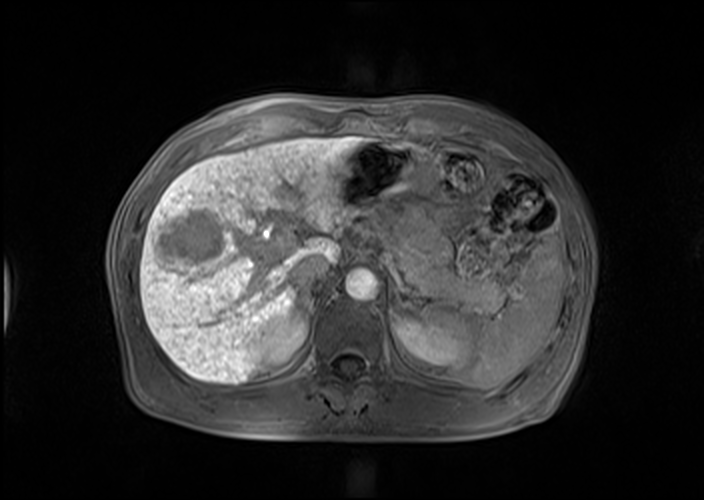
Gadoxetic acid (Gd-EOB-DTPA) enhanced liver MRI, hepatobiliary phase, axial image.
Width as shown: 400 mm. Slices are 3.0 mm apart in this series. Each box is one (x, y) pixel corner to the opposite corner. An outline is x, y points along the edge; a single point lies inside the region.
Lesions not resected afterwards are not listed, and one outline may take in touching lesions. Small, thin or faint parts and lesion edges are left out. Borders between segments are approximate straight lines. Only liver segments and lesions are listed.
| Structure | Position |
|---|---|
| S1 | outline 310,236 314,238 318,236 331,238 339,248 337,257 330,261 319,253 310,253 300,257 295,263 288,263 286,258 290,254 297,252 304,245 304,240 307,240 |
| S3 | outline 300,138 355,138 355,145 345,154 337,176 341,215 329,231 322,231 308,217 300,203 300,190 290,181 288,158 282,144 |
| S4 | outline 268,144 281,144 287,158 291,183 284,181 281,184 279,193 285,200 283,207 250,213 186,173 204,160 239,154 |
| S5 | outline 184,172 251,214 254,260 268,268 279,268 287,262 291,264 289,269 144,309 140,262 148,224 164,192 |
| S6 | outline 280,272 285,272 283,279 293,286 295,301 285,313 265,322 257,359 247,374 247,381 216,383 190,375 164,351 146,321 144,310 |
| liver lesion | (154, 208) to (225, 265); lying in S5; 42 mm across on this slice; hypointense to the surrounding liver |